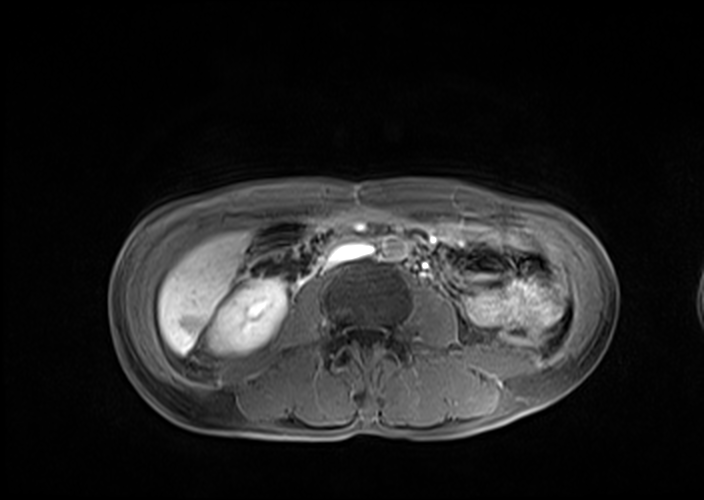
Gadoxetic acid (Gd-EOB-DTPA) enhanced liver MRI, hepatobiliary phase, axial image.
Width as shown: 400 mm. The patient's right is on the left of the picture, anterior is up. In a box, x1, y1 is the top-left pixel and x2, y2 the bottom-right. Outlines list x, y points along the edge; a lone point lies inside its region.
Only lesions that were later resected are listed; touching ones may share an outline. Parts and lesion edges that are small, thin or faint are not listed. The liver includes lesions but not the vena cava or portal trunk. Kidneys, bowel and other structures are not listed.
The liver lies at outline 240,232 247,232 249,245 235,275 229,278 227,293 199,332 195,345 185,355 178,355 162,339 158,317 158,298 168,272 177,268 188,252 206,242. The right back muscle group (paraspinal) lies at x1=240 y1=354 x2=355 y2=423. The left back muscle group (paraspinal) is seen at x1=384 y1=354 x2=499 y2=423.
No resected lesion lies on this slice.